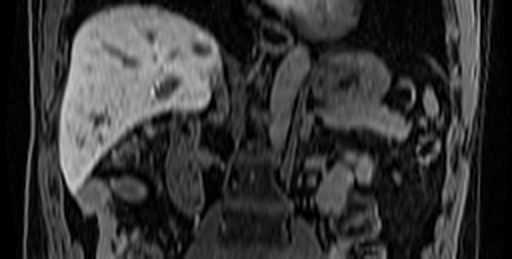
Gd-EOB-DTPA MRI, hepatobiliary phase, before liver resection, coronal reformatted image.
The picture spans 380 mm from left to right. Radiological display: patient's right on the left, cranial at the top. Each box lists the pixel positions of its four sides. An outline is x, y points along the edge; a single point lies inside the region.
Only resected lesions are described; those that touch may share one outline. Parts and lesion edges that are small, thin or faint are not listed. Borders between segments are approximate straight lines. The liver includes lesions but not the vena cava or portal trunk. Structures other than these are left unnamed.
{"liver": "left=60, top=4, right=217, bottom=193", "spleen": "left=424, top=86, right=437, bottom=116"}
No resected lesion lies on this slice.